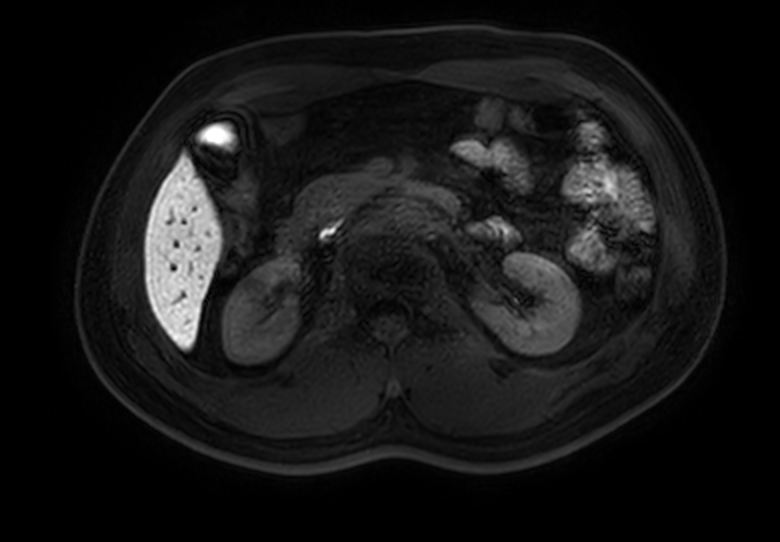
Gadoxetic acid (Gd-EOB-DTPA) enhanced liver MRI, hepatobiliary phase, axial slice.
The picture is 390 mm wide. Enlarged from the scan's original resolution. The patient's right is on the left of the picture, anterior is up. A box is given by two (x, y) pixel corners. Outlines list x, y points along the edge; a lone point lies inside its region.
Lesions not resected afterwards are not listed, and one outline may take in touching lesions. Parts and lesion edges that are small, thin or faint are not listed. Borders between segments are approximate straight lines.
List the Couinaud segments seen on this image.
Segments V and VI.
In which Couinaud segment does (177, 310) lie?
Segment VI.
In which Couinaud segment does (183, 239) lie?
Segment V.